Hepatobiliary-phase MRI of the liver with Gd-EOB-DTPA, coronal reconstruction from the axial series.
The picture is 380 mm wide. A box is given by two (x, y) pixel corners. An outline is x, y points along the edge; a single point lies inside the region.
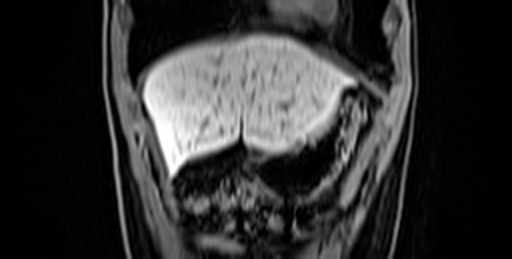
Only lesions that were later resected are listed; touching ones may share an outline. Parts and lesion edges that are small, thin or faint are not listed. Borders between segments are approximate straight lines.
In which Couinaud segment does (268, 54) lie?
S2.
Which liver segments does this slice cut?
S2, S3, S4, S5 and S8.
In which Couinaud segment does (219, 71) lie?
S4.